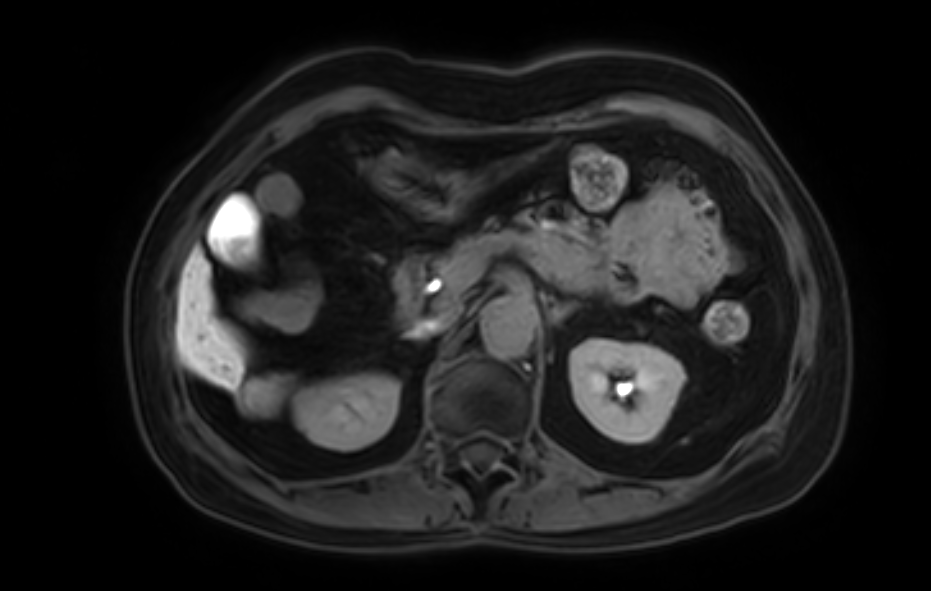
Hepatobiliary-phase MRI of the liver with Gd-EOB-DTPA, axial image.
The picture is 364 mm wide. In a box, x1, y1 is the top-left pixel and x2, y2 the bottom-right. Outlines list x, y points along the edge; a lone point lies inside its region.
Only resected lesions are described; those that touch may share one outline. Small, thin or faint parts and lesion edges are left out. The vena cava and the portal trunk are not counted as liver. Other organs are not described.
{"liver": "outline 199,241 213,272 211,313 245,346 242,375 233,392 191,371 176,351 181,274 190,248 and point (267, 397)", "focal liver lesion": "outline 279,374 289,378 285,407 276,415 256,414 247,401 247,385 254,379 272,379; 19 mm across on this slice; hypointense relative to the liver"}